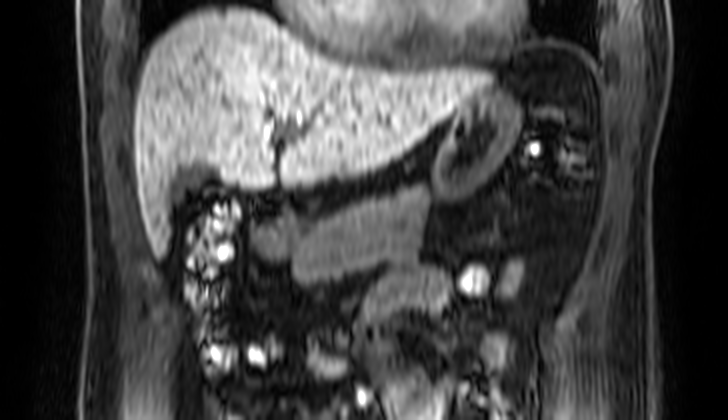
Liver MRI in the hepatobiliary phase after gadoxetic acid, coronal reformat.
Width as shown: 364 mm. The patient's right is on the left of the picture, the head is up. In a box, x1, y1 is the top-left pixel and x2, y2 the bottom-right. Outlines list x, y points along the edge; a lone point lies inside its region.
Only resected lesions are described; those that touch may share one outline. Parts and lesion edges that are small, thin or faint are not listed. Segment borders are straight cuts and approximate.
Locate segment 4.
Outline 225,8 260,12 307,52 297,115 269,111 265,117 271,182 264,187 231,183 210,163 222,146 218,141 230,134 222,53 210,38 214,12.
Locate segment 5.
Outline 136,124 224,124 229,133 217,141 221,146 209,163 206,159 189,163 171,177 167,185 169,238 162,255 156,254 148,238 140,206.
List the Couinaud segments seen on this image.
Segments 2, 3, 4, 5 and 8.
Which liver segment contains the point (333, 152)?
Segment 3.
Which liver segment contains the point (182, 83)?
Segment 8.
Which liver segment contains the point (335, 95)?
Segment 2.